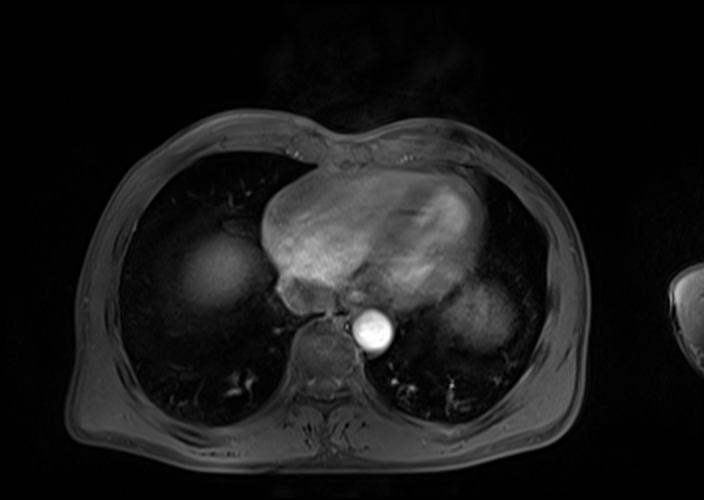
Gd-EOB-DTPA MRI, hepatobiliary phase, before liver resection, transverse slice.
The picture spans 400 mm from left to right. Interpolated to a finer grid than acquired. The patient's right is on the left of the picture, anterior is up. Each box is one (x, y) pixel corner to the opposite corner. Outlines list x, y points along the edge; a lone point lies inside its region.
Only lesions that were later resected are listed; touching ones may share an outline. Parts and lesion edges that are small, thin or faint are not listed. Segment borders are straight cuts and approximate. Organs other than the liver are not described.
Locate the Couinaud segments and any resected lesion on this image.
Couinaud segment VIII: outline 216,240 231,244 241,254 245,262 245,279 231,297 202,301 188,291 188,266 192,256 204,244.
No resected lesion lies on this slice.